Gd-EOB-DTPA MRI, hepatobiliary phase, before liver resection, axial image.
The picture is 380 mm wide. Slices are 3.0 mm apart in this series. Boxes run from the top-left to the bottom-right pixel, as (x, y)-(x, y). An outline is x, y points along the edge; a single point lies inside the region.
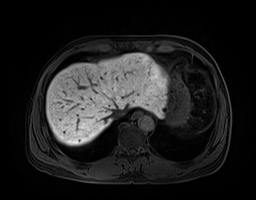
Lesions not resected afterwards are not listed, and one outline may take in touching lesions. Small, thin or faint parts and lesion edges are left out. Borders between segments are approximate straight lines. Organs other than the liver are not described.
On this slice:
- Segment 2: outline (130, 53) (142, 53) (147, 55) (166, 76) (166, 102) (162, 109) (163, 117) (159, 117) (141, 106) (127, 105) (123, 108) (116, 106) (91, 64) (91, 63) (95, 64) (103, 60) (116, 58)
- Segment 4: outline (76, 63) (90, 63) (95, 73) (115, 105) (115, 108) (110, 110) (55, 78) (57, 74) (62, 70)
- Segment 7: outline (104, 118) (109, 118) (110, 122) (92, 139) (80, 144) (68, 144) (59, 140) (52, 129) (53, 127)
- Segment 8: outline (54, 78) (108, 109) (111, 111) (110, 114) (103, 118) (90, 119) (51, 127) (46, 113) (46, 99) (47, 91)
- Hepatic lesion: outline (79, 139) (80, 139) (81, 140) (81, 141) (80, 142) (79, 142) (78, 141) (78, 140); in segment 7; measuring 6 mm on this slice; darker than the surrounding parenchyma